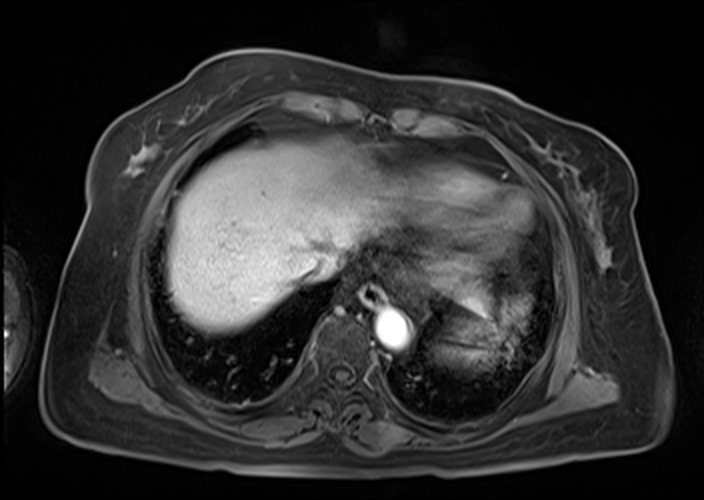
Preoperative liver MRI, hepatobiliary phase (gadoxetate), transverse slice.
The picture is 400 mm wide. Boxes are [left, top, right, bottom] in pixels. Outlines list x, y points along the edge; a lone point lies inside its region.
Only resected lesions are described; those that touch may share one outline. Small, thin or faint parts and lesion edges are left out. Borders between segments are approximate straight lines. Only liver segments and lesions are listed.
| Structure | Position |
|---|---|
| segment I | outline 328,252 333,252 337,256 337,271 325,281 314,281 314,274 320,271 318,256 |
| segment II | box [328, 138, 389, 249] and point (476, 301) |
| segment IV | outline 322,138 329,138 327,251 320,249 214,165 238,148 265,148 280,140 315,142 |
| segment VII | [172, 286, 287, 329] |
| segment VIII | outline 212,164 323,250 317,256 317,265 301,277 288,281 287,285 170,285 168,244 178,204 |